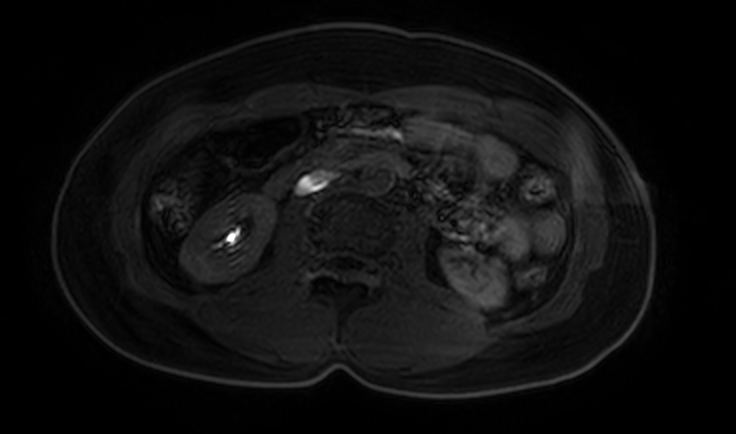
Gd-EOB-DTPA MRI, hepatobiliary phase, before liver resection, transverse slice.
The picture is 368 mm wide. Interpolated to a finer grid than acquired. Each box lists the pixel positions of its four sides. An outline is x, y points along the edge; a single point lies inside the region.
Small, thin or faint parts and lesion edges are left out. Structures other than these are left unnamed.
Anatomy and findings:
- Right back muscle group (paraspinal): outline (268, 286) (309, 286) (311, 299) (331, 308) (333, 329) (329, 345) (315, 359) (266, 361) (216, 337) (204, 317) (208, 304) (247, 296)
- Left back muscle group (paraspinal): outline (384, 292) (429, 302) (444, 314) (461, 314) (481, 322) (485, 328) (481, 347) (461, 363) (431, 371) (366, 363) (348, 341) (348, 322) (352, 312) (377, 304)